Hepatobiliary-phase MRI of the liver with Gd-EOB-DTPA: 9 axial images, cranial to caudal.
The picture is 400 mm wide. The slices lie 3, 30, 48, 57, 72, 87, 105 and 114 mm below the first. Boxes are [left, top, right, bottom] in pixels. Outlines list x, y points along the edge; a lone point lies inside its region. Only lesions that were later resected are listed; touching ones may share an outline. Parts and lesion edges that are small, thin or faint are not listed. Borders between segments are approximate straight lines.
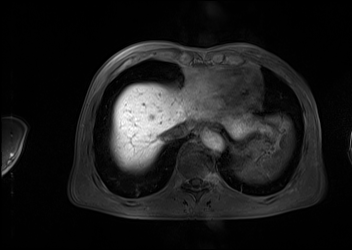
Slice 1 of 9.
Cuts segments II, IV, VII and VIII. Focal liver lesion 2 at [149, 109, 154, 114], located in segment VIII, longest diameter 7 mm here.
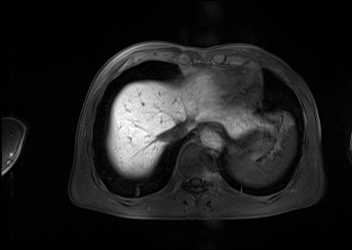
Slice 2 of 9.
Cuts segments II, IV, VII and VIII.
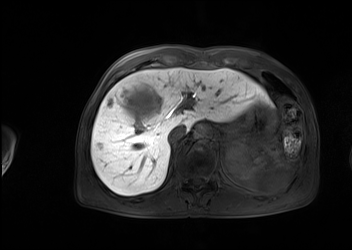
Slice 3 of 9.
Cuts segments I, II, IV, VII and VIII. Focal liver lesion 1 at [126, 87, 163, 120], located in segment VIII, partly also segment IV, 45 mm across on this slice, hypointense to the surrounding liver.
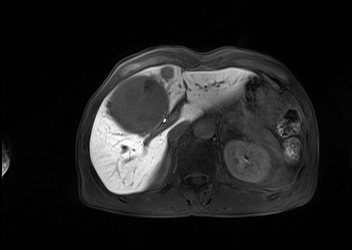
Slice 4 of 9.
Cuts segments I, III, IV, V and VI. Focal liver lesion 1 at [107, 66, 174, 135], located in segment V with extension into segment IV, measuring 90 mm on this slice, darker than the surrounding parenchyma.
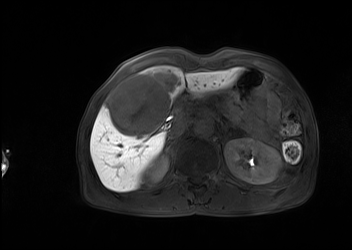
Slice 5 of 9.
Cuts segments III, IV, V and VI. Focal liver lesion 1 at [103, 68, 181, 138], lying in segment V with extension into segment IV, 95 mm across on this slice, hypointense relative to the liver.
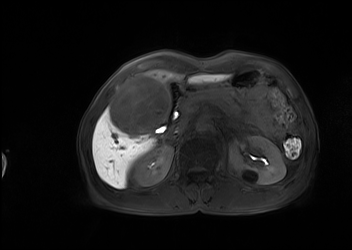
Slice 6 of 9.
Cuts segments III, IV, V and VI. Focal liver lesion 1 at [108, 75, 170, 138], located in segment V with extension into segment IV, 75 mm across on this slice, darker than the surrounding parenchyma.
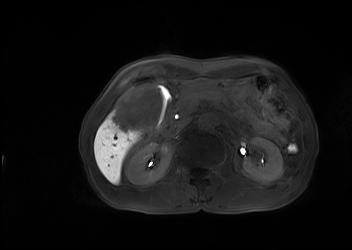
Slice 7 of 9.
Cuts segments IV, V and VI. Focal liver lesion 1 at [113, 84, 163, 131], in segment V with extension into segment IV, measuring 66 mm on this slice, hypointense to the surrounding liver.
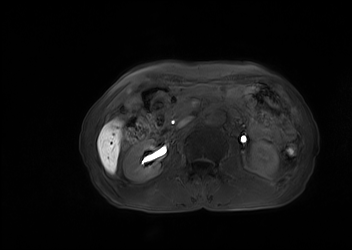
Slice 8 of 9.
Cuts the liver.
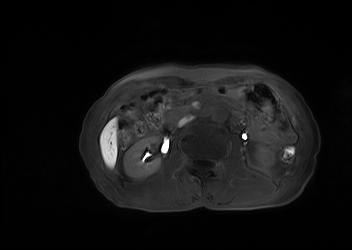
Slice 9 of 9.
Cuts the liver.
Summary: focal liver lesion 1 in segment V with extension into segment IV, up to 97 mm across; focal liver lesion 2 in segment VIII, up to 7 mm across; later resected.